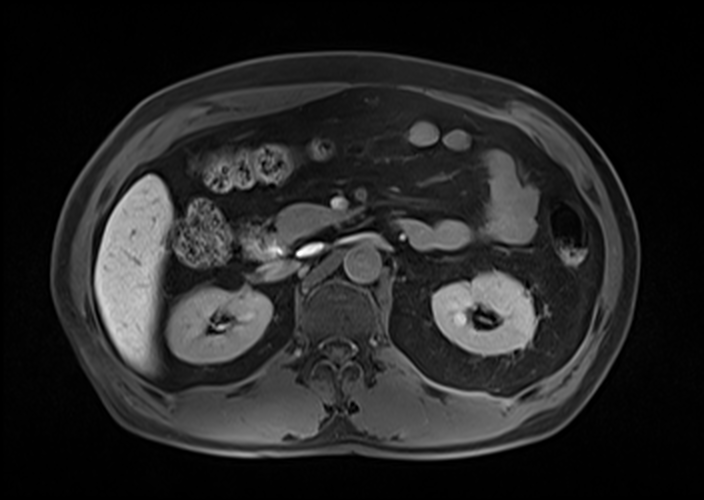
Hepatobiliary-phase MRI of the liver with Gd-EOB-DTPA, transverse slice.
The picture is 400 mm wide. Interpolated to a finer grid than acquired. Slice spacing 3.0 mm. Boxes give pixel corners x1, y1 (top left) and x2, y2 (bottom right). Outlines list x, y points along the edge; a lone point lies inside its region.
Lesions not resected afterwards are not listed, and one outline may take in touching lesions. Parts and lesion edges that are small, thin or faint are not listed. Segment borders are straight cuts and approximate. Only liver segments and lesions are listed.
Segment V occupies x1=98 y1=174 x2=171 y2=263. Segment VI lies at x1=94 y1=264 x2=159 y2=369.